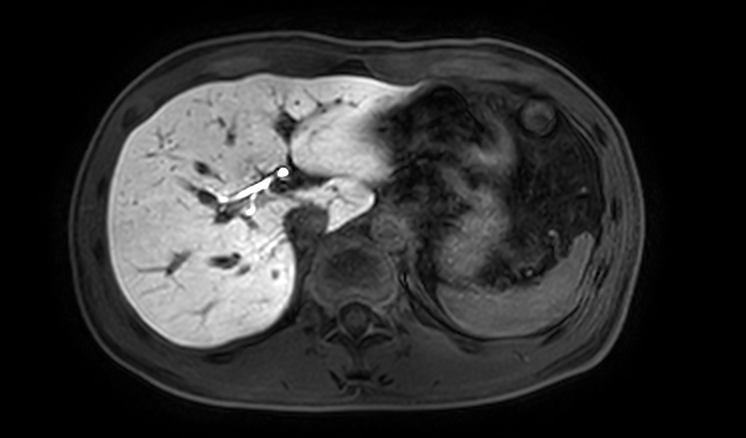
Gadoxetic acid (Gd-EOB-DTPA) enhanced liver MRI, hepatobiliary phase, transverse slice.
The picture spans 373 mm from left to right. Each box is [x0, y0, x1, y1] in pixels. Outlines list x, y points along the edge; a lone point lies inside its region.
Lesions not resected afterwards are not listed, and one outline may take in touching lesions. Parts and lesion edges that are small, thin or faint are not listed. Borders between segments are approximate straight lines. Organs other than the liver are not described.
S1 lies at (343, 199). S3 lies at (334, 114). S4 is seen at (242, 119). S5 lies at (158, 225). S6 is seen at (208, 306).